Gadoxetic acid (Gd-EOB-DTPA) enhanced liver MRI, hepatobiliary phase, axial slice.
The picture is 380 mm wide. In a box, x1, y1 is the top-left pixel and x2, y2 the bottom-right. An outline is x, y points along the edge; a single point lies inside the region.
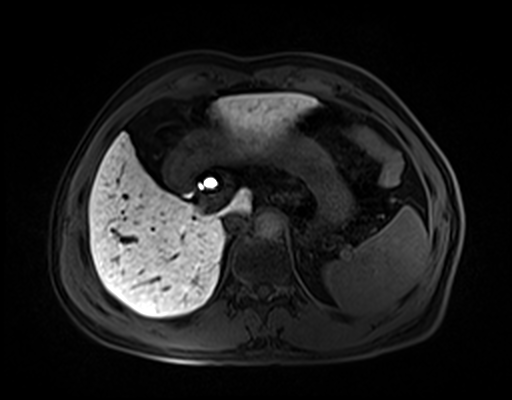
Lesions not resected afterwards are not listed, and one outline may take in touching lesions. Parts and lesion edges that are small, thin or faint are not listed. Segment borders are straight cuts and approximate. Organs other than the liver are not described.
{"Couinaud segment I": "(242, 202)", "Couinaud segment III": "(255, 120)", "Couinaud segment V": "(124, 197)", "Couinaud segment VI": "(158, 275)"}
This slice passes through no resected lesion.